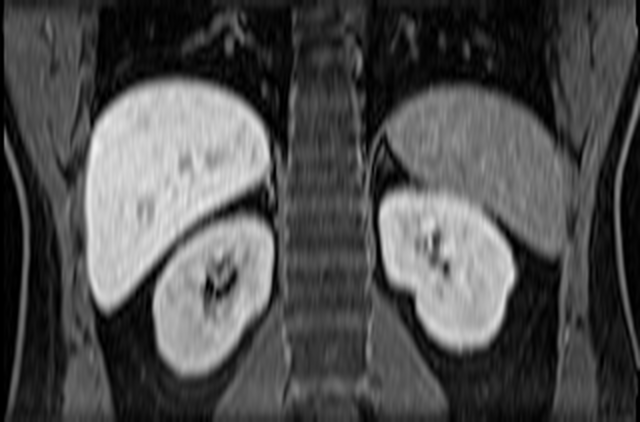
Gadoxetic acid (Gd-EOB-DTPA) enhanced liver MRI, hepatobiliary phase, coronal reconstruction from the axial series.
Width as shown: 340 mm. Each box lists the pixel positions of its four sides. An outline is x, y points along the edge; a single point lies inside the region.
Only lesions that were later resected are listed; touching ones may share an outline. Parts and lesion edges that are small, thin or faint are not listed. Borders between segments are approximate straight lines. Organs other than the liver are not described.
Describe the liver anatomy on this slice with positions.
Couinaud segment VI lies at (126, 229). Couinaud segment VII: (175, 136).